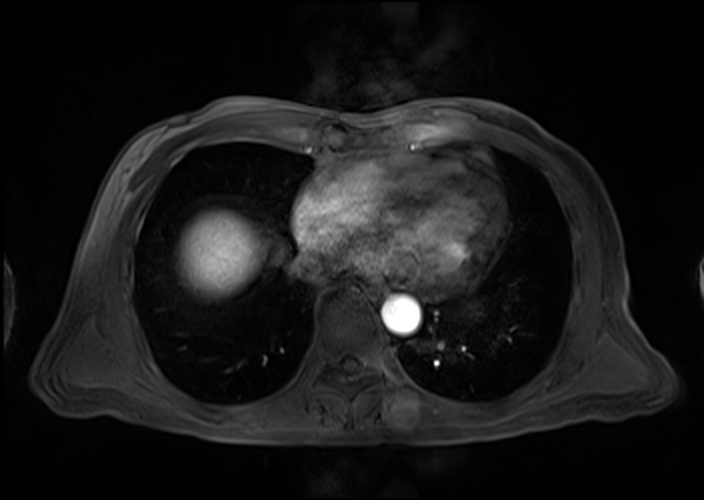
Hepatobiliary-phase MRI of the liver with Gd-EOB-DTPA, axial image.
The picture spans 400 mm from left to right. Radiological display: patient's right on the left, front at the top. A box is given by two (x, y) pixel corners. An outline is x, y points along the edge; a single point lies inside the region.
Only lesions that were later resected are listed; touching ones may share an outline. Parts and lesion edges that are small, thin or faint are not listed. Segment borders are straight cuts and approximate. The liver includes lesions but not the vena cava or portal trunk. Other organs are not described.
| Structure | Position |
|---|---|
| liver | outline (208, 212) (231, 212) (247, 220) (263, 240) (263, 259) (253, 275) (237, 289) (217, 297) (204, 297) (194, 291) (178, 267) (184, 230) (190, 222) |
No resected lesion lies on this slice.